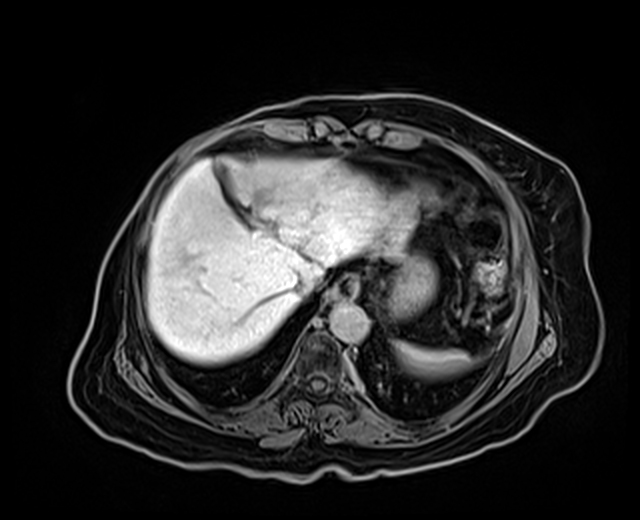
Preoperative liver MRI, hepatobiliary phase (gadoxetate), axial image.
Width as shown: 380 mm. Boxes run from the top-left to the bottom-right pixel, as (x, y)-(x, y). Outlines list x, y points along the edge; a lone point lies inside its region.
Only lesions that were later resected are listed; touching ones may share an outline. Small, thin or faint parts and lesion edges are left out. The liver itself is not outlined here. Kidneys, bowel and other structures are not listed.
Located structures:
- Spleen: outline (396, 348) (403, 350) (418, 364) (449, 364) (454, 360) (465, 360) (467, 367) (463, 373) (456, 373) (449, 377) (418, 375) (404, 367) (402, 362) (396, 359)